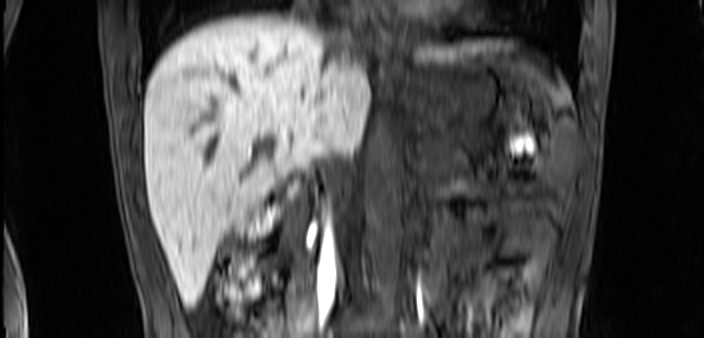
Preoperative liver MRI, hepatobiliary phase (gadoxetate), coronal reformatted image.
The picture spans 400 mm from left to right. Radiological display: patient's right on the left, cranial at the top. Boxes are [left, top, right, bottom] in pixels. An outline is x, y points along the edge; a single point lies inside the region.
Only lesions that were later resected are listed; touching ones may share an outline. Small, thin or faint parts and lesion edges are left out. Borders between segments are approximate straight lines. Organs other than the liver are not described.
S1 lies at outline 339,58 348,58 365,69 369,80 371,109 361,146 352,163 346,157 337,157 334,163 297,163 304,143 293,142 294,133 302,130 318,85. S2 is seen at outline 457,42 514,42 515,51 489,52 486,57 459,57 456,62 415,62 412,56 418,48 454,48. S4 lies at outline 319,37 321,37 323,46 325,48 339,48 341,53 341,57 337,59 337,61 333,64 333,67 325,70 321,83 318,77 320,72 318,67 320,61. S5 occupies outline 212,148 301,148 301,152 287,183 271,189 250,216 233,221 223,233 209,269 210,249 200,241 200,233 226,178 222,167 226,159. S6 occupies outline 144,148 205,148 206,152 211,148 225,159 221,165 225,178 199,233 199,241 209,249 207,283 190,316 152,225. S7 lies at outline 144,121 160,121 171,132 192,132 203,143 211,143 211,147 144,147. S8 lies at outline 221,16 286,16 321,33 319,83 301,130 291,138 303,147 212,147 192,131 171,131 160,120 144,120 146,80 156,59 179,37 204,32 205,21.
No lesion that was later resected is cut by this slice.